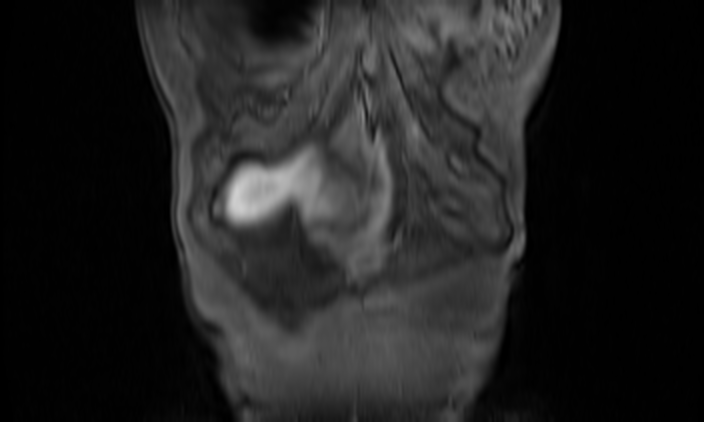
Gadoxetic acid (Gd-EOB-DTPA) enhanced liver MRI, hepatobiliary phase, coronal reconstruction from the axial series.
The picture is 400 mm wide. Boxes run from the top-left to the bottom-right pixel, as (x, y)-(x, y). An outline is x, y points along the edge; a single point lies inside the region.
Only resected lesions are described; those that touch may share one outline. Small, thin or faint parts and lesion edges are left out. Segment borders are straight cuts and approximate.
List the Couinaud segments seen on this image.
S3 and S4.
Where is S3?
(312, 210).
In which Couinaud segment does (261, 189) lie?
S4.